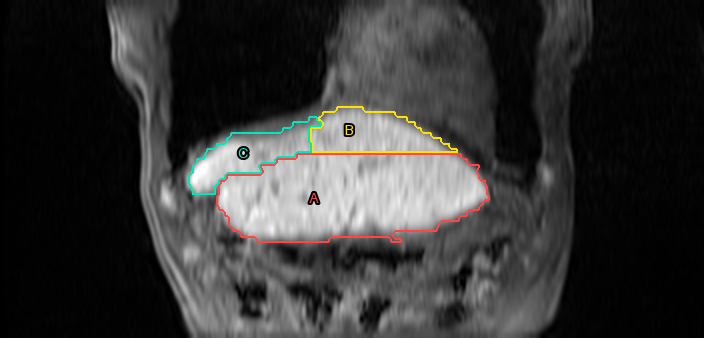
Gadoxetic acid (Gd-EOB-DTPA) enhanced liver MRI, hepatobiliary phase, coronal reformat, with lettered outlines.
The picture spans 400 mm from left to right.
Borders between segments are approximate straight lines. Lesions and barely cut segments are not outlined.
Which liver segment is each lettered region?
A: segment 3
B: segment 2
C: segment 4